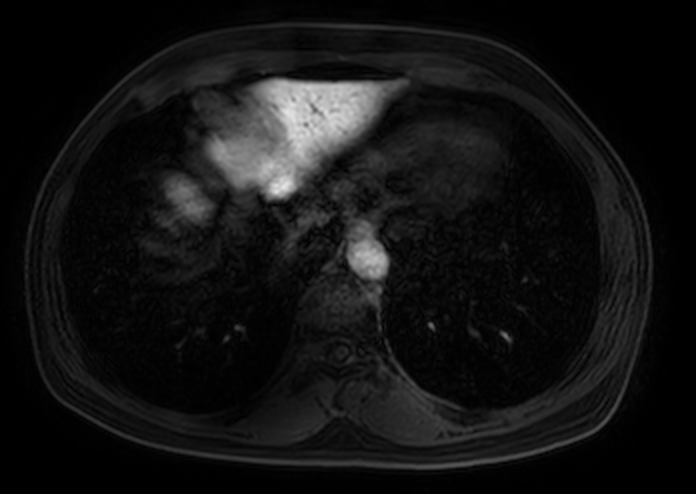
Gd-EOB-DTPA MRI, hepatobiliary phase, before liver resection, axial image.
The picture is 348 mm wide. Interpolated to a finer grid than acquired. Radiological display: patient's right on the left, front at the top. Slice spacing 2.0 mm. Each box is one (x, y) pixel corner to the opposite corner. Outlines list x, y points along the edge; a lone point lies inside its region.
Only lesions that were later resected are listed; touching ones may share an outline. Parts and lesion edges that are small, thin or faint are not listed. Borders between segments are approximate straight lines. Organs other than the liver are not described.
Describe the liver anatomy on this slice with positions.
Segment 2 lies at outline 266,78 403,83 385,96 371,121 339,149 334,149 295,193 278,197 244,115 244,90. Segment 4 lies at outline 242,114 245,116 273,191 218,135 231,130 240,121. Segment 8 occupies outline 216,134 251,168 251,171 279,199 262,197 254,193 251,189 236,187 228,183 220,175 220,172 216,169 212,161 212,154 210,153 212,136.